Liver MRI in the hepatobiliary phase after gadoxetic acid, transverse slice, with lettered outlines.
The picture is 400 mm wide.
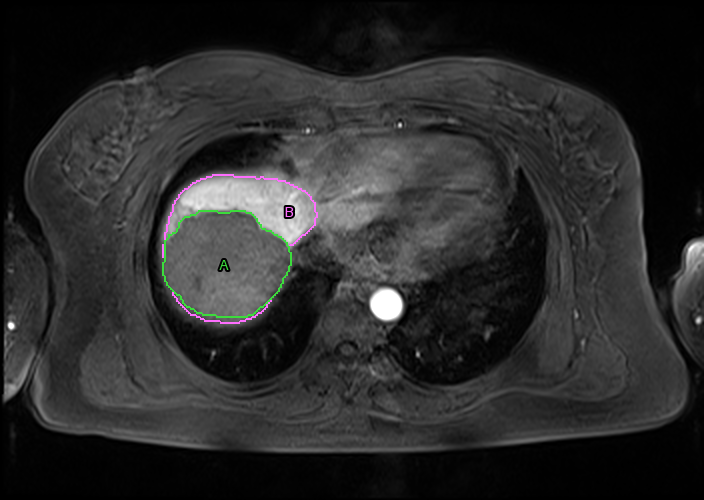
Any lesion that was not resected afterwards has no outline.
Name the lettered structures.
A: lesion (later resected)
B: liver